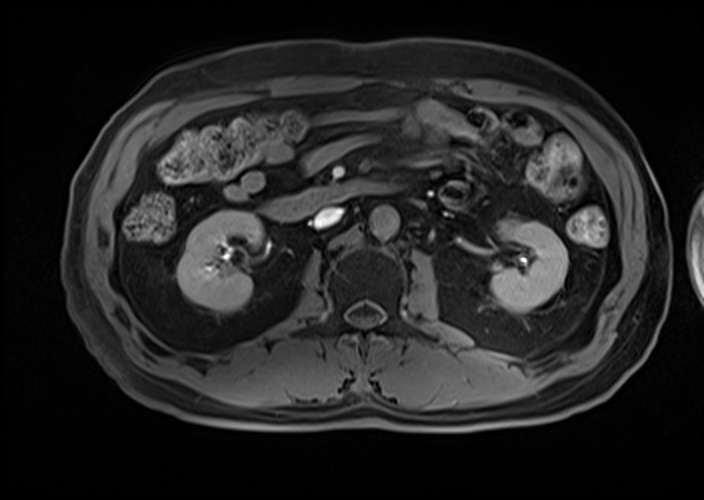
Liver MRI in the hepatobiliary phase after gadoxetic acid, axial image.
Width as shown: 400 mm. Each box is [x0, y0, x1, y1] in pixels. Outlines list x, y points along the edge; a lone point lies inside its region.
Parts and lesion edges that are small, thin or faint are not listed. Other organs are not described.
The right paraspinal musculature lies at [208, 340, 357, 403]. The left paraspinal musculature lies at [368, 342, 525, 407].